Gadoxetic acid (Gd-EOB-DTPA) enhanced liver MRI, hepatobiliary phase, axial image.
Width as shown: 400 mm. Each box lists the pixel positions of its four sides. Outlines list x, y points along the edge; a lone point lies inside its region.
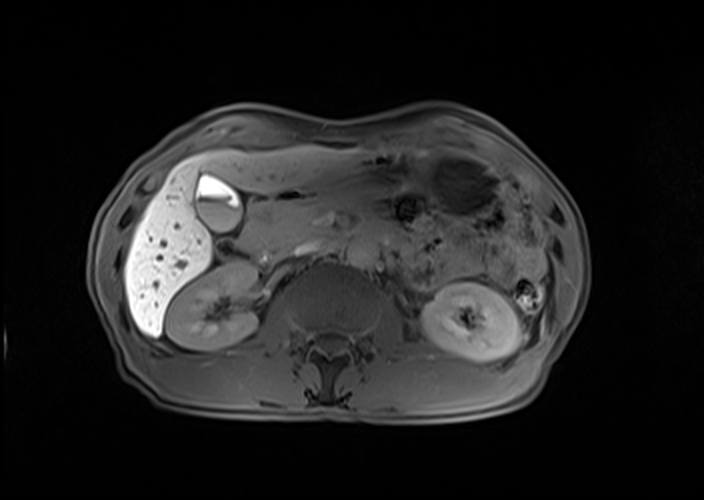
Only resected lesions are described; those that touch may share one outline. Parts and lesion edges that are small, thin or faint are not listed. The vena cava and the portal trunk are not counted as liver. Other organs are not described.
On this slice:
- Liver: outline (298, 144) (327, 146) (332, 150) (363, 150) (363, 153) (333, 173) (294, 183) (293, 187) (279, 191) (246, 191) (212, 173) (211, 169) (200, 169) (193, 188) (193, 209) (197, 221) (211, 234) (209, 265) (169, 298) (159, 337) (140, 331) (126, 297) (124, 264) (146, 208) (174, 166) (182, 158) (193, 158) (206, 150) (255, 154)
- Right paraspinal musculature: left=168, top=354, right=319, bottom=407
- Left paraspinal musculature: left=338, top=360, right=501, bottom=409
No lesion that was later resected is cut by this slice.